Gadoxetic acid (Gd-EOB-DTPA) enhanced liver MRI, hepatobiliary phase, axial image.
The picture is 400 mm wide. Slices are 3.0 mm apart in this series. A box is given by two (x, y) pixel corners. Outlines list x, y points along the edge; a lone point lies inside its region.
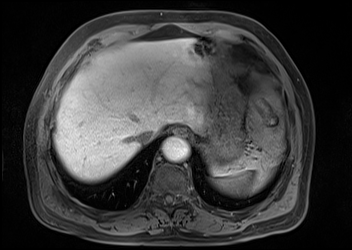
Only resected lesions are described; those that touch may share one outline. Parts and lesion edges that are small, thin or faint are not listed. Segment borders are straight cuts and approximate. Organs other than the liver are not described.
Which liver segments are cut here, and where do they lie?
Couinaud segment I occupies outline (154, 121) (157, 121) (158, 122) (159, 122) (162, 124) (161, 127) (156, 132) (154, 132) (151, 130) (147, 129) (148, 126). Couinaud segment II is seen at outline (175, 39) (192, 39) (191, 52) (201, 59) (208, 69) (208, 90) (203, 103) (203, 123) (199, 130) (196, 130) (183, 122) (177, 121) (163, 124) (156, 120) (130, 45) (130, 43) (156, 42). Couinaud segment IV is seen at outline (127, 44) (130, 46) (155, 119) (147, 127) (81, 70) (101, 53). Couinaud segment VII: outline (127, 141) (132, 141) (138, 144) (136, 151) (113, 172) (97, 180) (84, 180) (77, 177) (69, 171) (62, 161) (64, 159). Couinaud segment VIII lies at outline (80, 70) (141, 123) (146, 129) (129, 138) (129, 140) (61, 159) (55, 141) (57, 116) (62, 98).